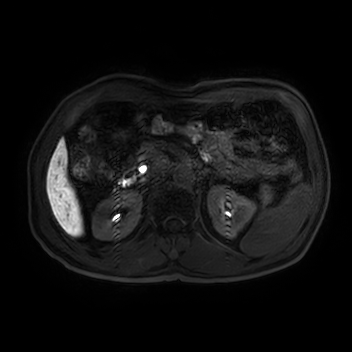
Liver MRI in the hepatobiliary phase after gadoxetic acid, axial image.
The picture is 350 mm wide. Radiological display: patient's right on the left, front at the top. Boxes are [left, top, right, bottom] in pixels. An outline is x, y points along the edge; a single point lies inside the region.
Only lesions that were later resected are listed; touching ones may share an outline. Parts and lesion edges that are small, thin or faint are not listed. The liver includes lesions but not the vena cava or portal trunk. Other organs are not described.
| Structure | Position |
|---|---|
| liver | outline 62,136 62,141 67,149 66,176 77,203 81,219 82,231 78,235 67,232 60,224 52,209 47,190 48,168 53,152 59,144 |
| spleen | outline 300,185 305,185 309,188 309,197 305,216 297,230 285,242 274,246 262,254 246,252 241,247 242,240 248,231 256,224 257,218 263,212 270,211 285,202 287,196 |
| right paraspinal musculature | outline 150,237 153,238 156,244 163,239 169,241 170,249 166,252 163,248 160,250 167,257 163,263 140,270 117,269 106,265 106,261 109,258 |
| left paraspinal musculature | outline 197,236 205,239 231,257 242,261 241,267 231,271 203,271 182,264 182,255 186,249 180,250 178,248 178,241 180,238 186,238 191,243 |